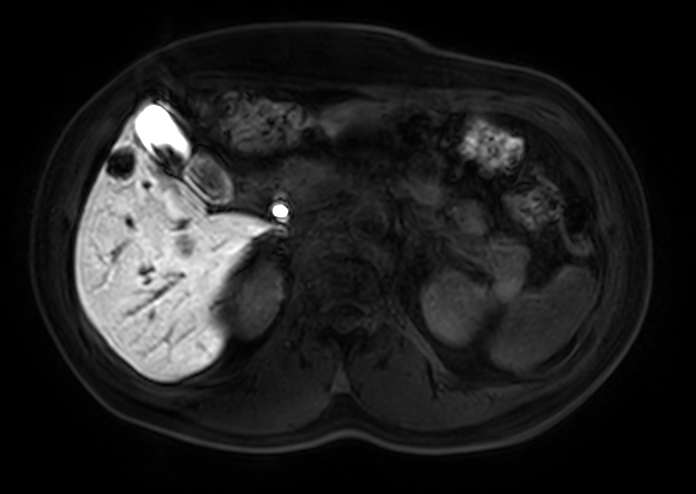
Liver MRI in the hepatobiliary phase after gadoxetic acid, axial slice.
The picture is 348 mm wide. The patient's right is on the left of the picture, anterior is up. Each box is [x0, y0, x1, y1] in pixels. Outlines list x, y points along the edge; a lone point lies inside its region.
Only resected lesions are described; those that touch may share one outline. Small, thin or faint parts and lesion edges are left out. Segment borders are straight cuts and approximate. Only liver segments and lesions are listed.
S5 is seen at (137, 221). S6 lies at (165, 323). The liver lesion occupies [104, 140, 139, 183], in S5, measuring 23 mm on this slice, hypointense to the surrounding liver.